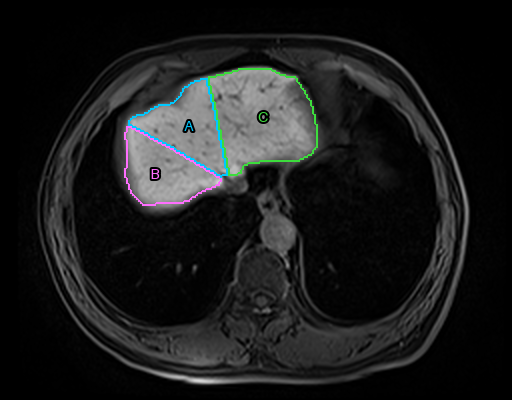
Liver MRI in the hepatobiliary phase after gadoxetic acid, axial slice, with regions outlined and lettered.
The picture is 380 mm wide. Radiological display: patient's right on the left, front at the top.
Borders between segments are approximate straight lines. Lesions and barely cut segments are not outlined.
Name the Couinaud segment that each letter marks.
A: segment IV
B: segment VIII
C: segment II